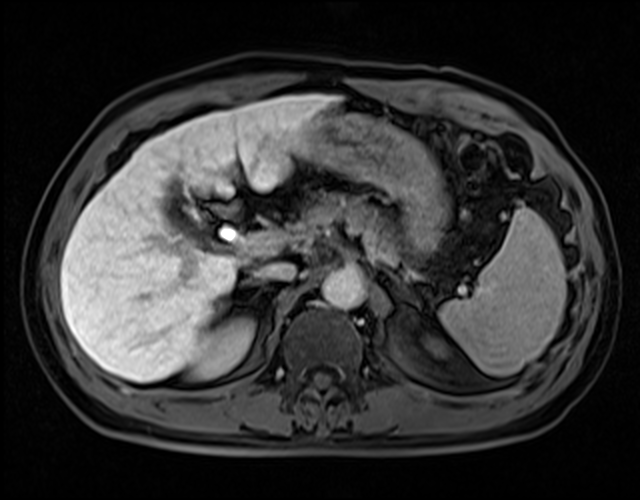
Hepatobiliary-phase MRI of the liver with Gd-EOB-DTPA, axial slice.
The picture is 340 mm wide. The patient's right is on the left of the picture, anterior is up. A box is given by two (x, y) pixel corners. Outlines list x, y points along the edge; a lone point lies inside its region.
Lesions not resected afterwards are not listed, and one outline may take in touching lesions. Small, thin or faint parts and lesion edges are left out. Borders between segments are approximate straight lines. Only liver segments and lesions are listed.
Segment III lies at (266, 131). Segment IV lies at (200, 151). Segment V lies at (121, 232). Segment VI is seen at (142, 328).
No lesion that was later resected is cut by this slice.